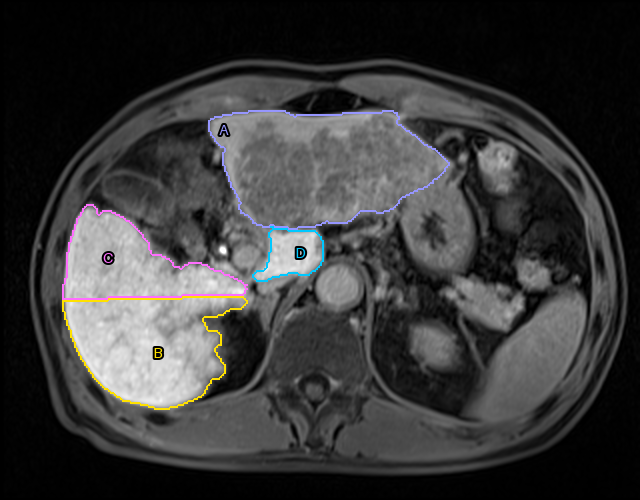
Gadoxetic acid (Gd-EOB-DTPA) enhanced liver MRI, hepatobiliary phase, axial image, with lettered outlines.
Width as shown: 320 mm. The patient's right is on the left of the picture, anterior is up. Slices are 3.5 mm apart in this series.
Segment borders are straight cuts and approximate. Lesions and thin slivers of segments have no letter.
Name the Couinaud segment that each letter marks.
A: segment 3
B: segment 6
C: segment 5
D: segment 1